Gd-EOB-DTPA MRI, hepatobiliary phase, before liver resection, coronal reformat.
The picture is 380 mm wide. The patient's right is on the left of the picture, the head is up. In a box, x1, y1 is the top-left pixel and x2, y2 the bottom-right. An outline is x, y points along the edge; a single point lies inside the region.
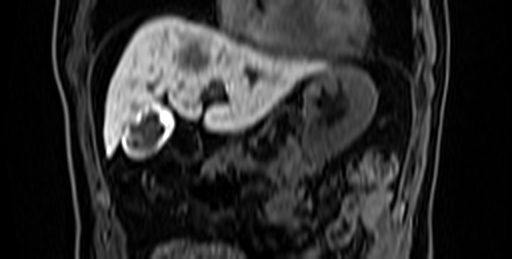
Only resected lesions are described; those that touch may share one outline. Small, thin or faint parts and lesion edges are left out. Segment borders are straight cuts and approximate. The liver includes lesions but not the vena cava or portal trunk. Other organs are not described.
The liver occupies outline 157,16 178,16 188,24 204,24 237,45 271,57 307,57 325,67 297,80 245,128 208,128 206,124 208,110 225,105 228,99 222,80 213,80 201,90 199,116 182,116 163,92 155,104 135,114 115,148 107,153 104,114 110,82 134,33. The lesion occupies x1=172 y1=32 x2=213 y2=72, in segment IV, longest diameter 38 mm here, darker than the surrounding parenchyma.